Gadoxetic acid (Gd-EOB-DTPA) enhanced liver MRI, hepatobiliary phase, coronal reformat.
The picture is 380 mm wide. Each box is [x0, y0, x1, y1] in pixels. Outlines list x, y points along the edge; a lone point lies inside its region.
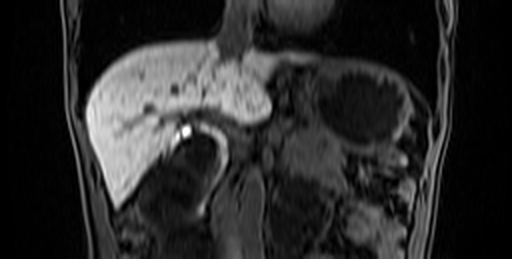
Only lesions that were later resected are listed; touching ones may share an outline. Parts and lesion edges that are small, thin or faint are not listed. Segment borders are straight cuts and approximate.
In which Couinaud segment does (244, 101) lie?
Segment I.
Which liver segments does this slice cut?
Segments I, II, IV, V and VIII.
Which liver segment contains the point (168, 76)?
Segment VIII.